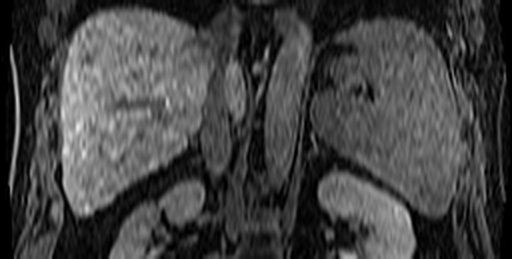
Hepatobiliary-phase MRI of the liver with Gd-EOB-DTPA, coronal reformat.
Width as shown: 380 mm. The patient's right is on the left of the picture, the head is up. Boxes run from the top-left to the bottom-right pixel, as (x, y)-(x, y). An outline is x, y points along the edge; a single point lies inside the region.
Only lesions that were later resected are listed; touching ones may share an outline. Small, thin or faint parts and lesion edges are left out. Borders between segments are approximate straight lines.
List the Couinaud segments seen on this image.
S1, S5, S7 and S8.
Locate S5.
Outline (62, 97) (203, 97) (203, 104) (195, 132) (178, 153) (174, 153) (168, 161) (163, 161) (154, 169) (149, 169) (142, 177) (137, 177) (125, 185) (105, 205) (99, 205) (91, 213) (76, 213) (64, 189).
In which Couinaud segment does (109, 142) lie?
S5.
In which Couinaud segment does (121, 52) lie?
S8.
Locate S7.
Outline (200, 41) (203, 45) (205, 45) (207, 49) (207, 55) (211, 61) (211, 71) (209, 74) (208, 80) (206, 75) (206, 69) (204, 67) (206, 61) (202, 59) (202, 45).